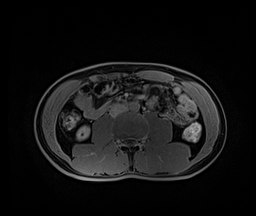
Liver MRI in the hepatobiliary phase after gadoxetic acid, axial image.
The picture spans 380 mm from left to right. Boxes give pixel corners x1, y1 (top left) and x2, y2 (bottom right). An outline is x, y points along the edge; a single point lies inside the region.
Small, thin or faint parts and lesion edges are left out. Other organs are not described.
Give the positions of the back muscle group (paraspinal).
Right back muscle group (paraspinal): outline 113,145 115,146 116,153 122,152 127,156 126,167 115,174 105,174 103,172 94,172 92,174 86,174 79,171 72,164 72,161 75,157 88,156 91,154 98,153. The left back muscle group (paraspinal) occupies outline 150,143 153,143 165,151 187,157 189,159 189,164 184,169 182,169 175,173 171,173 169,171 155,171 147,173 139,172 134,165 135,155 139,153 145,154 146,146.